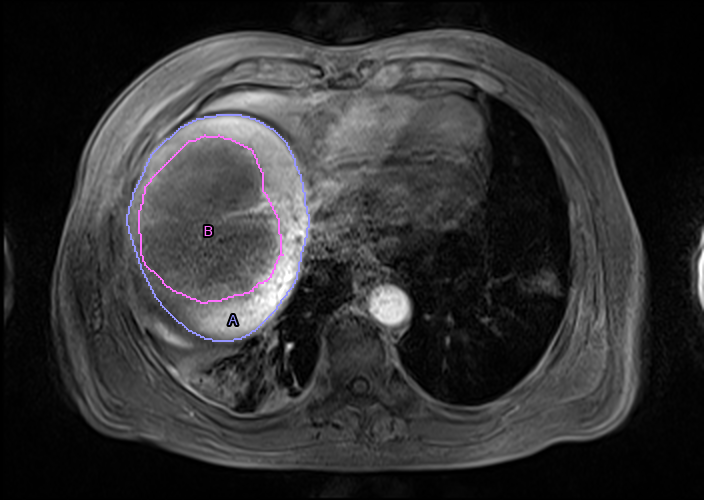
Gadoxetic acid (Gd-EOB-DTPA) enhanced liver MRI, hepatobiliary phase, axial slice, with regions outlined and lettered.
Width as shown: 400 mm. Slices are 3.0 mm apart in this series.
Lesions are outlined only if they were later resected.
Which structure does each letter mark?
A: liver
B: lesion (later resected)